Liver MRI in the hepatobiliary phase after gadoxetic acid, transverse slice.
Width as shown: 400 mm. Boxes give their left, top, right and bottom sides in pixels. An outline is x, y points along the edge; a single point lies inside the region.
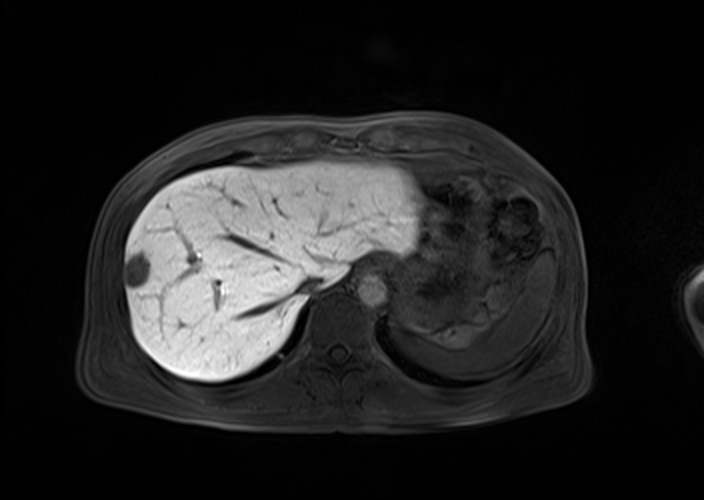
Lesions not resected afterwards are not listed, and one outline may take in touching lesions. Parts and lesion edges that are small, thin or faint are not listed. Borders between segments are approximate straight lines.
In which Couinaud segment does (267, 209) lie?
Segment IV (left medial section).
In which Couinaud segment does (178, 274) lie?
Segment VIII (right anterior section, superior).
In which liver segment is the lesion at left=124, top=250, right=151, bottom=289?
Segment VIII.
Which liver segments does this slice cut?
Segments I, II, IV, VII and VIII.